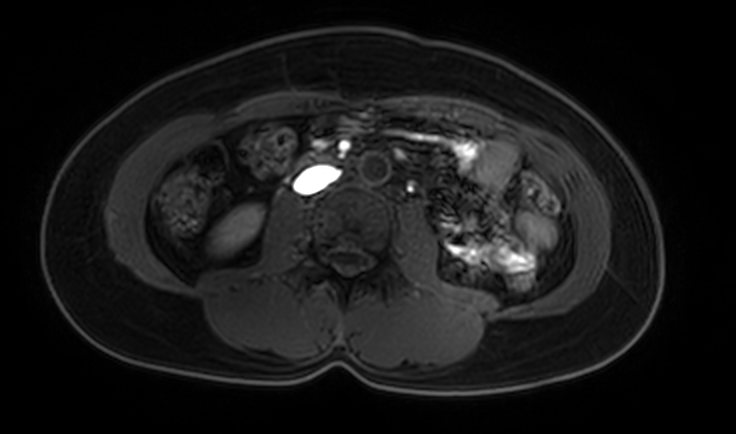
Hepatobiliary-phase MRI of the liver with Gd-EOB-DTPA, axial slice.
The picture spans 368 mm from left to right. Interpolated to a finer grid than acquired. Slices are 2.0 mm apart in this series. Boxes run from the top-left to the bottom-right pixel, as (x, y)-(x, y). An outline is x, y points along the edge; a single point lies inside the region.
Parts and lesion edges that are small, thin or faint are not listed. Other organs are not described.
The right back muscle group (paraspinal) occupies outline (264, 280) (281, 282) (296, 294) (329, 292) (337, 308) (335, 339) (321, 351) (299, 359) (288, 359) (277, 351) (259, 347) (236, 349) (218, 339) (206, 321) (208, 296) (243, 290). The left back muscle group (paraspinal) lies at outline (414, 286) (435, 288) (473, 308) (483, 322) (477, 347) (467, 357) (445, 365) (424, 365) (413, 359) (400, 361) (399, 365) (368, 363) (356, 349) (348, 325) (354, 290) (387, 302).